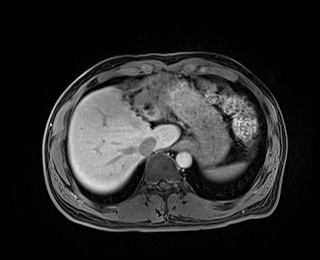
Gadoxetic acid (Gd-EOB-DTPA) enhanced liver MRI, hepatobiliary phase, axial image.
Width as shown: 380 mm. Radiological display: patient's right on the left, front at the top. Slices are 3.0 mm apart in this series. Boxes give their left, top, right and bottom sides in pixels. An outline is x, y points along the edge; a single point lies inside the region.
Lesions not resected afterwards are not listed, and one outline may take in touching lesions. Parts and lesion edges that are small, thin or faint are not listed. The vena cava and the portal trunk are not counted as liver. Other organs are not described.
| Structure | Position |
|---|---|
| liver | left=68, top=87, right=179, bottom=192 |
| spleen | left=204, top=162, right=246, bottom=179 |
This slice passes through no resected lesion.